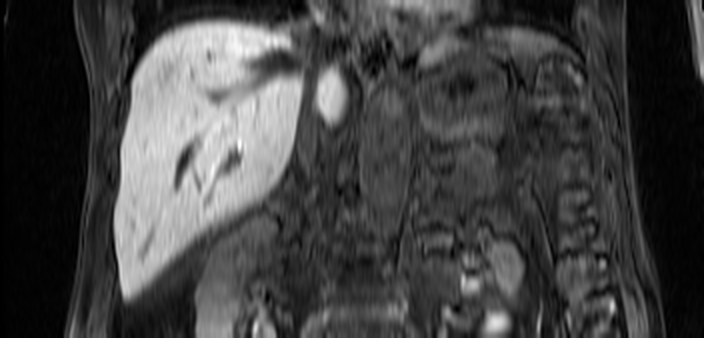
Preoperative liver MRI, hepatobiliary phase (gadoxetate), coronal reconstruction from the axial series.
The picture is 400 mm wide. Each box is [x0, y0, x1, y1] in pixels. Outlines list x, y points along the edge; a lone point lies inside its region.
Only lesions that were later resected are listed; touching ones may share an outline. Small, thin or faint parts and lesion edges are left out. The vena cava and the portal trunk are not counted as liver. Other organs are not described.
The liver is seen at [114, 16, 303, 300] and [314, 69, 347, 126].